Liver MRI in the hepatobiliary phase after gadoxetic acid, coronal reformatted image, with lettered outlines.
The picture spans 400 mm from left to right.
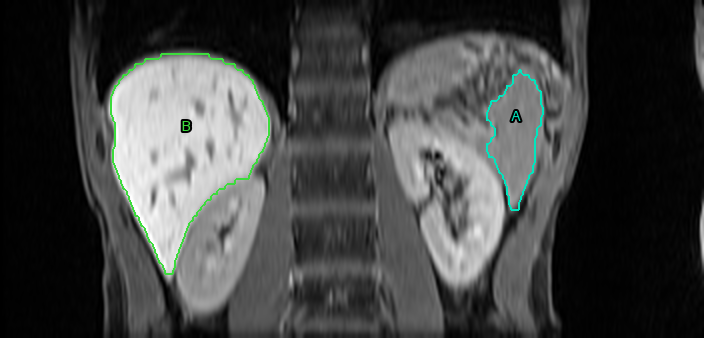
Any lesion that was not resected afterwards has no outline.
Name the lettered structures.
A: spleen
B: liver